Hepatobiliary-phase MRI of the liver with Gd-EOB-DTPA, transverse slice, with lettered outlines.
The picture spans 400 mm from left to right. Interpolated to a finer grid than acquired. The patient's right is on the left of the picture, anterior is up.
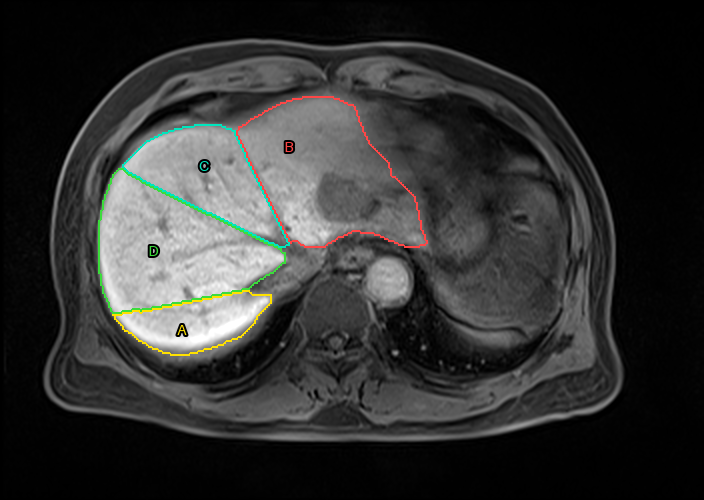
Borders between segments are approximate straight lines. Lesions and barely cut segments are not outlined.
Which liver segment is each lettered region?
A: segment VII
B: segment II
C: segment IV
D: segment VIII